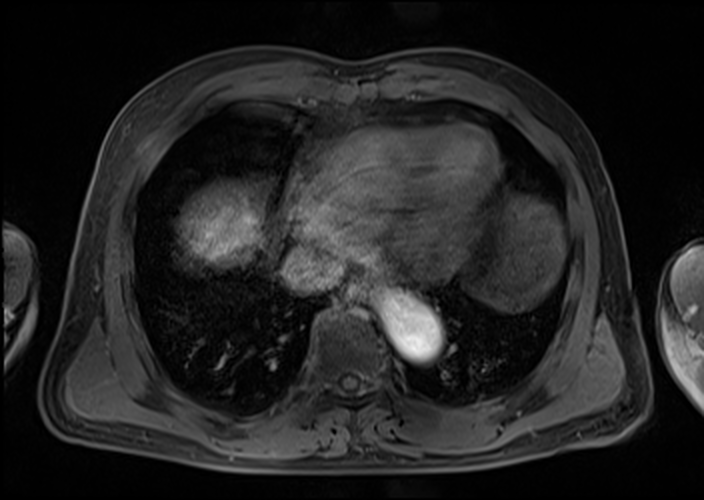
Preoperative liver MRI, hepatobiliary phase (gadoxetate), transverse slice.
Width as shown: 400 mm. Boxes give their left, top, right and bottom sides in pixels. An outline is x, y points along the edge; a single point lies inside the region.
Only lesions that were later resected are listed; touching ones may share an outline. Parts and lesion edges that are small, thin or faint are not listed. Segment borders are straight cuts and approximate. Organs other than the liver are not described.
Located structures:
- Segment IV (left medial section): outline (230, 206) (239, 208) (251, 216) (253, 225) (251, 231) (247, 232) (249, 235) (204, 221) (215, 220) (222, 208) (229, 208)
- Segment VIII (right anterior section, superior): outline (200, 222) (209, 222) (245, 234) (249, 239) (229, 253) (219, 257) (206, 257) (194, 247) (196, 228)
This slice passes through no resected lesion.